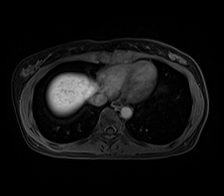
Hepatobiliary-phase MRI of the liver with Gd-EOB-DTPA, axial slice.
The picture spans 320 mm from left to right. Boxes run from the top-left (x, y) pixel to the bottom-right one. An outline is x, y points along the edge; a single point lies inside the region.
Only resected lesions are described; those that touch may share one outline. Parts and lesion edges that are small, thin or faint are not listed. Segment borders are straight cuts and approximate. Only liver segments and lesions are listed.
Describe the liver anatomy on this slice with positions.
Segment VII (right posterior section, superior): (60, 107). Segment VIII (right anterior section, superior) lies at (68, 87).